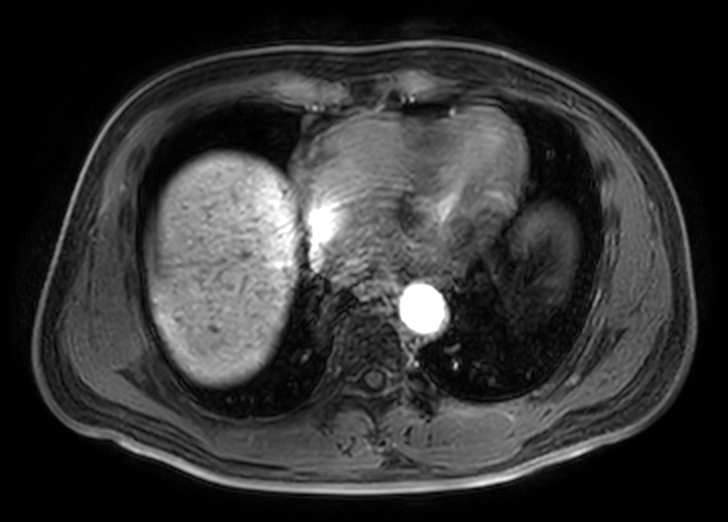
Gd-EOB-DTPA MRI, hepatobiliary phase, before liver resection, axial image.
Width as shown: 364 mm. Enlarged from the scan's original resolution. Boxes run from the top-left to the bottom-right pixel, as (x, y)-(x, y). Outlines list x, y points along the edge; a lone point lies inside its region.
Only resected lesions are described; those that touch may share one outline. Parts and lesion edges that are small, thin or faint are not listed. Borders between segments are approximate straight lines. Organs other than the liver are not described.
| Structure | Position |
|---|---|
| S4 | outline (214, 154) (237, 154) (269, 166) (281, 180) (291, 206) (291, 223) (186, 169) |
| S7 | outline (290, 252) (293, 279) (281, 325) (263, 361) (247, 375) (219, 383) (206, 383) (188, 373) (174, 357) (156, 321) (150, 272) |
| S8 | outline (184, 170) (291, 224) (293, 251) (150, 271) (164, 194) |